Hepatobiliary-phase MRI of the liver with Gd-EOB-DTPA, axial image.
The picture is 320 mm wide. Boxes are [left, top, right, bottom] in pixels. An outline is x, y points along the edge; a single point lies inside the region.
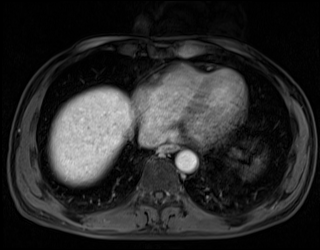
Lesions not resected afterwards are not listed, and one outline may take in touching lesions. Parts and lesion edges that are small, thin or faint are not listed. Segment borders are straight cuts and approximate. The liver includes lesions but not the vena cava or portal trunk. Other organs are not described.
{"liver": "[48, 86, 133, 180]"}
No resected lesion lies on this slice.